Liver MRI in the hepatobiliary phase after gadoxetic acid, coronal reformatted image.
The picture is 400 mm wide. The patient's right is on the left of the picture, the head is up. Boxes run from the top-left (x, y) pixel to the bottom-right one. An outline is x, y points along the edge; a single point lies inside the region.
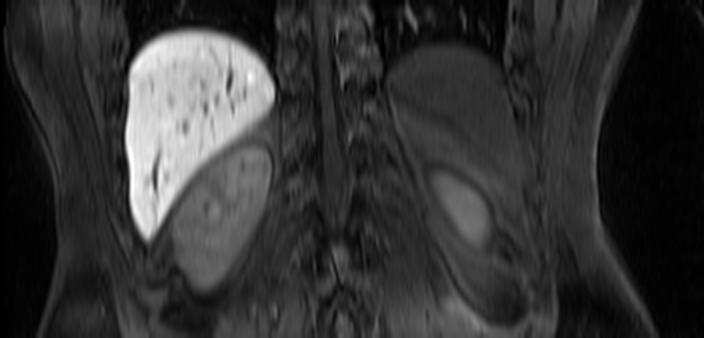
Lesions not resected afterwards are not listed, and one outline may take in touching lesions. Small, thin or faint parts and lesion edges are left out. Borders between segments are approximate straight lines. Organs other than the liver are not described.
{"S6": "outline 127,126 245,127 245,130 193,170 173,196 159,225 150,237 145,237 130,199", "S7": "(128, 32) to (273, 126)"}
No lesion that was later resected is cut by this slice.